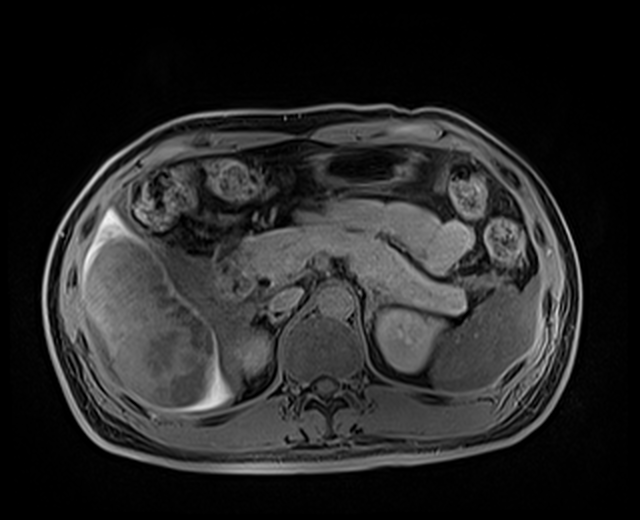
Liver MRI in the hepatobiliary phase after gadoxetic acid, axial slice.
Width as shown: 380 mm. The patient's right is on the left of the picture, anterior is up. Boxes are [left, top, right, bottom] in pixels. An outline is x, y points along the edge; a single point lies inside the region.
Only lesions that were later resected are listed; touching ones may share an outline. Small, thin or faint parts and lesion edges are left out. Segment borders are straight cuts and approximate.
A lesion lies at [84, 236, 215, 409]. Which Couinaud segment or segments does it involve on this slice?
Segments 5 and 6.
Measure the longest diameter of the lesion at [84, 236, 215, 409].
About 112 mm.
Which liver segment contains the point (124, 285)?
Segment 5.
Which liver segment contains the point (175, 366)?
Segment 6.
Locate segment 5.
[84, 212, 203, 331].
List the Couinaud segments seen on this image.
Segments 5 and 6.
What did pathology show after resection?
Hepatocellular carcinoma.